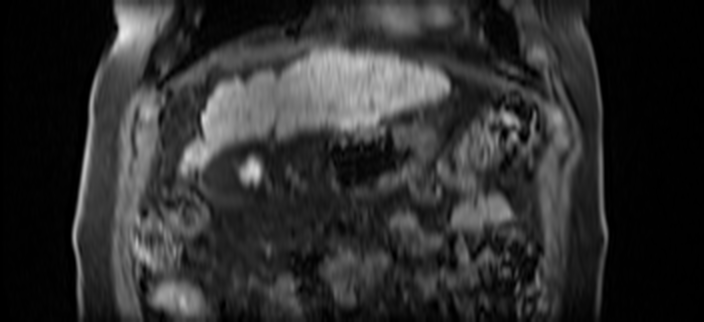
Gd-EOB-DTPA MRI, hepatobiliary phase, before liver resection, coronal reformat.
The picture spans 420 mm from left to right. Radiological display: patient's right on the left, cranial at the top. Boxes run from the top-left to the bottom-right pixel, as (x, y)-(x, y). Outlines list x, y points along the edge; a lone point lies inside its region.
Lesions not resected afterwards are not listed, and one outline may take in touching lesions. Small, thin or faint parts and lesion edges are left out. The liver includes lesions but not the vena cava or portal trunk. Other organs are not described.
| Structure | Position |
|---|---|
| liver | outline (311, 50) (396, 55) (398, 60) (402, 55) (400, 65) (436, 65) (449, 76) (449, 94) (354, 130) (297, 130) (277, 140) (271, 125) (266, 135) (235, 135) (234, 145) (215, 150) (206, 165) (187, 165) (187, 174) (182, 174) (182, 152) (204, 139) (200, 117) (222, 81) (248, 86) (255, 75) (272, 75) (278, 81) |
This slice passes through no resected lesion.